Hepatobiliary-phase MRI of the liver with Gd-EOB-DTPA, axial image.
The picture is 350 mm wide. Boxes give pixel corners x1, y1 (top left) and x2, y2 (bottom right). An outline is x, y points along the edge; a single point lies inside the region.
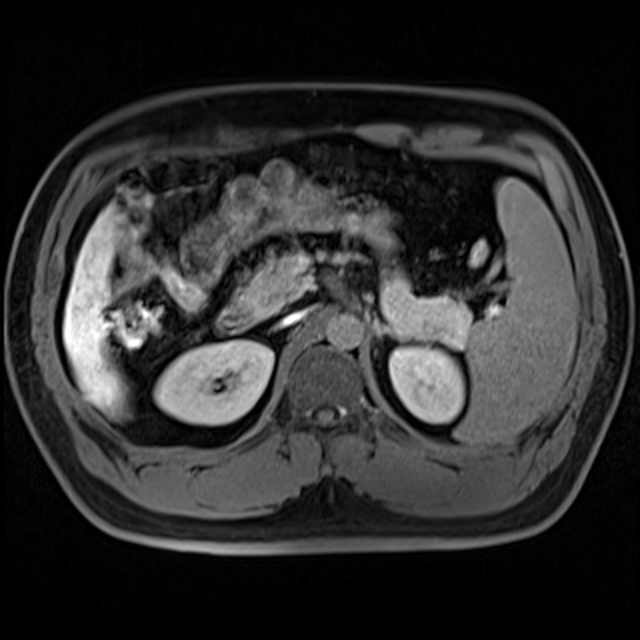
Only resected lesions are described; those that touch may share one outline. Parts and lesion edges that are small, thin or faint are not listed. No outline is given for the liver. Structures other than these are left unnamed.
{"spleen": "x1=456 y1=180 x2=577 y2=443", "right paraspinal muscle group (erector spinae)": "x1=134 y1=436 x2=317 y2=517", "left paraspinal muscle group (erector spinae)": "x1=334 y1=436 x2=525 y2=517"}